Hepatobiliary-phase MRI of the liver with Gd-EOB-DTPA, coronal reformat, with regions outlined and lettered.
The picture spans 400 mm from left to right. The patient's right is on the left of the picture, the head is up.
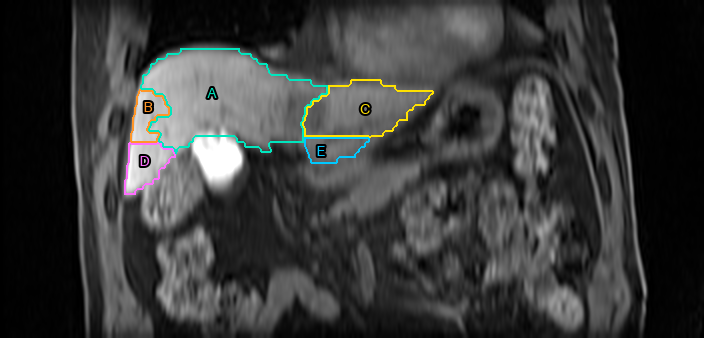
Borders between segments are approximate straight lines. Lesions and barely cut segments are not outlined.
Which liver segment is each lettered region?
A: S4
B: S8
C: S2
D: S5
E: S3